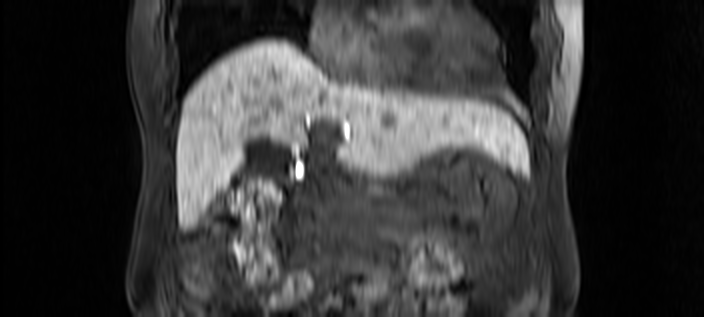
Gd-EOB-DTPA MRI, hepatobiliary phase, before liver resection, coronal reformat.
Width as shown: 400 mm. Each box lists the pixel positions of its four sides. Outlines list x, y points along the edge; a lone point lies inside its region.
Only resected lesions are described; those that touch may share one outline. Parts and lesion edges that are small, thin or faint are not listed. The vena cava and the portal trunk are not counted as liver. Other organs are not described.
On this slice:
- Liver: outline (253, 42) (292, 42) (329, 79) (496, 106) (523, 133) (531, 172) (513, 173) (484, 147) (437, 147) (398, 173) (359, 173) (336, 157) (346, 126) (306, 121) (306, 147) (247, 136) (241, 154) (247, 162) (212, 200) (197, 200) (197, 215) (179, 226) (176, 138) (188, 91) (221, 58)